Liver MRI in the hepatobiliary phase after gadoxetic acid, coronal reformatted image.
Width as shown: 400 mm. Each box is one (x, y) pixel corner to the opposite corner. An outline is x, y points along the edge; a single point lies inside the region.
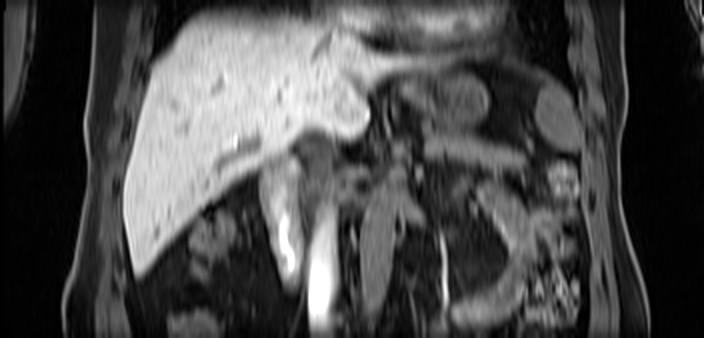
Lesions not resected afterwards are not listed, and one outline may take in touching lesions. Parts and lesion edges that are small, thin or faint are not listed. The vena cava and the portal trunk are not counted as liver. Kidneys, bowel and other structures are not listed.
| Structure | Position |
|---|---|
| liver | outline 194,11 288,16 322,32 323,46 339,53 422,58 433,67 385,73 372,89 363,89 366,80 356,73 345,73 337,83 353,85 367,101 369,125 358,142 335,142 320,126 301,126 284,152 232,179 163,244 146,274 135,274 124,220 132,143 152,70 |
| spleen | outline 541,90 560,90 571,101 569,114 575,122 576,147 557,147 538,125 |
This slice passes through no resected lesion.